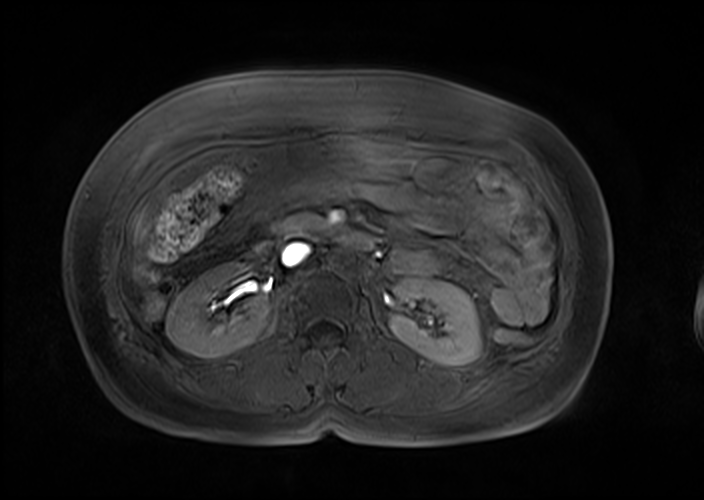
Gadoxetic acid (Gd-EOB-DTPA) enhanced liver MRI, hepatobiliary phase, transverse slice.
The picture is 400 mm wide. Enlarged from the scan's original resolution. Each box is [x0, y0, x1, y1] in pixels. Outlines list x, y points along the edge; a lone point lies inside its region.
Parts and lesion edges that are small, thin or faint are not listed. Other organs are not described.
The right paraspinal muscle group lies at (262, 384). The left paraspinal muscle group lies at (378, 381).